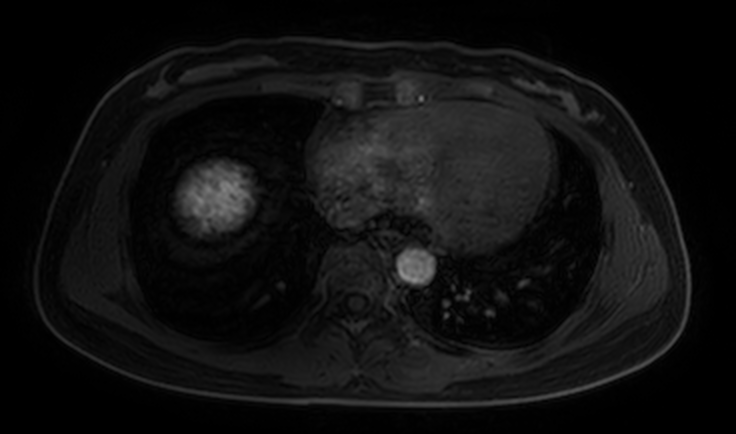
Liver MRI in the hepatobiliary phase after gadoxetic acid, axial slice.
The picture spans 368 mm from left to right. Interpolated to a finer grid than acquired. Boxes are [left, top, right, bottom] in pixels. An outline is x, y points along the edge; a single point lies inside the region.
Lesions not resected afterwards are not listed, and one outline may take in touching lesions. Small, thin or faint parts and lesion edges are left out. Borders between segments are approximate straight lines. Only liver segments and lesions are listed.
{"segment VIII (right anterior section, superior)": "outline 208,160 241,164 253,178 257,197 251,213 237,227 219,235 196,235 190,233 178,213 176,196 184,176"}
This slice passes through no resected lesion.